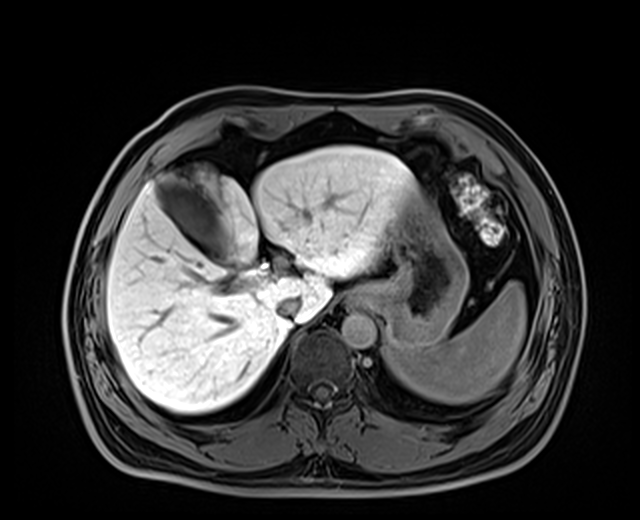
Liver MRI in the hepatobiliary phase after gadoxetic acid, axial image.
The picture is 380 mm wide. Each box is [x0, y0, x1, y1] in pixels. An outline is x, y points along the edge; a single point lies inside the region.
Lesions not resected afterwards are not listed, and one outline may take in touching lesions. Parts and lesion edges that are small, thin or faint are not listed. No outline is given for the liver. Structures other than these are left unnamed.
The spleen occupies outline 512,284 519,286 523,296 519,341 511,361 485,389 469,395 438,395 422,391 419,385 394,371 390,352 429,352 445,348 473,330.